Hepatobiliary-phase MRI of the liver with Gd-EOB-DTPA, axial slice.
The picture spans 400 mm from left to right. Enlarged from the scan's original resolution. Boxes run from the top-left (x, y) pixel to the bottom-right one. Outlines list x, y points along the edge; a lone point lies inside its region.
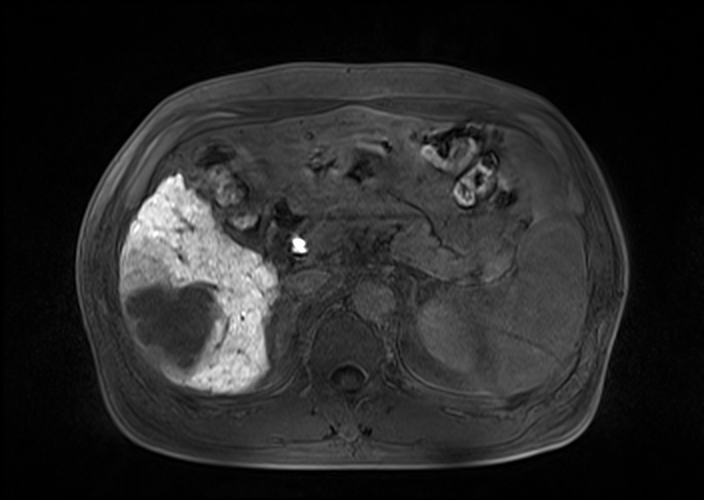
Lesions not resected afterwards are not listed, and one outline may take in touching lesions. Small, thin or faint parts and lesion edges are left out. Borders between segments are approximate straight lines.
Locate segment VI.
(120, 288) to (273, 393).
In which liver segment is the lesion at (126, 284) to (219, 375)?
Segment VI.
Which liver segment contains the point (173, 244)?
Segment V.
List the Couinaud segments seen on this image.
Segments V and VI.
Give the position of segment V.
(120, 174) to (277, 293).
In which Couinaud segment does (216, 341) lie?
Segment VI.